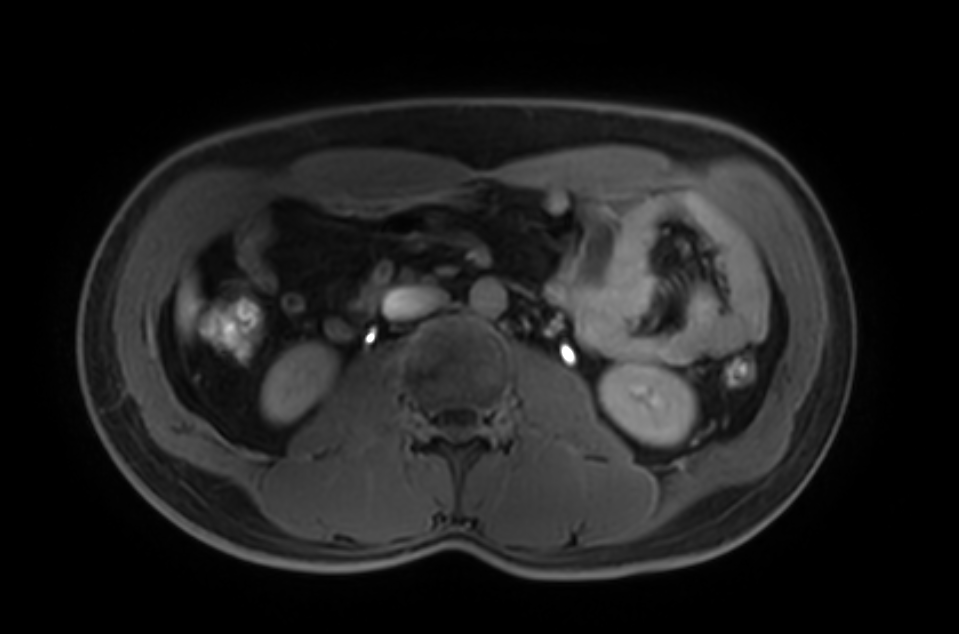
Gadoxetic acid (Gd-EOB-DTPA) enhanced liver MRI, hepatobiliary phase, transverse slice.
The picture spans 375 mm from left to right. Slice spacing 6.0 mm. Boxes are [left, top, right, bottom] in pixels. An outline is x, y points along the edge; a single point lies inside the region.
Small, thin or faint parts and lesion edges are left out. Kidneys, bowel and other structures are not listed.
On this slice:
- Right paraspinal muscle group (erector spinae): outline 356,445 440,456 451,479 451,503 433,514 431,531 380,542 356,542 338,531 332,542 322,542 290,533 265,508 263,484 276,463 285,459 328,463
- Left paraspinal muscle group (erector spinae): outline 523,440 554,440 583,461 646,470 655,506 630,533 611,540 589,540 579,529 568,547 521,547 491,538 471,517 466,475 484,454 511,454